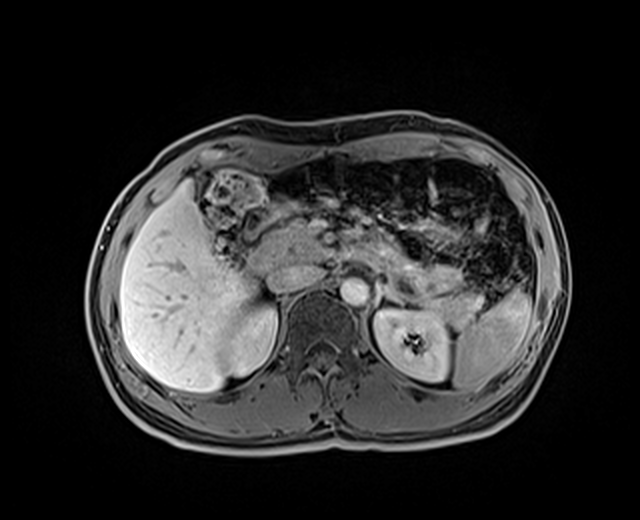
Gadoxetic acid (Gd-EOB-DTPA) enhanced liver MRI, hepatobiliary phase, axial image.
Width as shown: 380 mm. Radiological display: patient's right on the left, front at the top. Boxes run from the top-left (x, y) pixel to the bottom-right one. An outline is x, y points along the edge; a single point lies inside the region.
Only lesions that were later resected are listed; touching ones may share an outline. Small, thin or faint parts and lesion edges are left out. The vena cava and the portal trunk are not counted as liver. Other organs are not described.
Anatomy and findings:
- Liver: (120, 178) to (249, 391)
- Spleen: (454, 296) to (527, 387)
- Right paraspinal muscle group (erector spinae): (194, 374) to (321, 431)
- Left paraspinal muscle group (erector spinae): (330, 378) to (459, 429)
No lesion that was later resected is cut by this slice.